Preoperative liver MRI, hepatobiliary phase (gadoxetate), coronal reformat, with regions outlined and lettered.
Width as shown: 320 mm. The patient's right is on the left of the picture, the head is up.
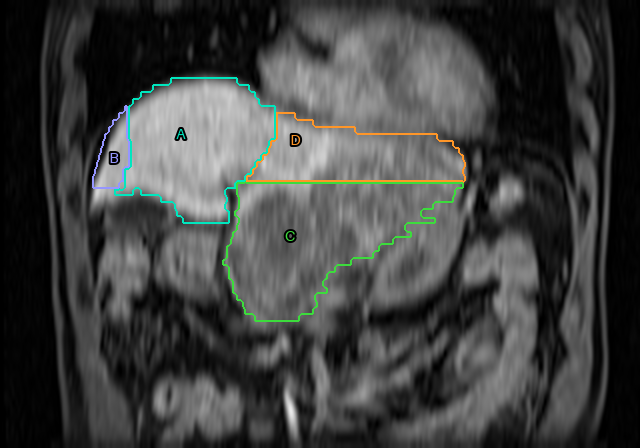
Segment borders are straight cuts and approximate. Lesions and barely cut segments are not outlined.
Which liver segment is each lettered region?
A: S4
B: S8
C: S3
D: S2